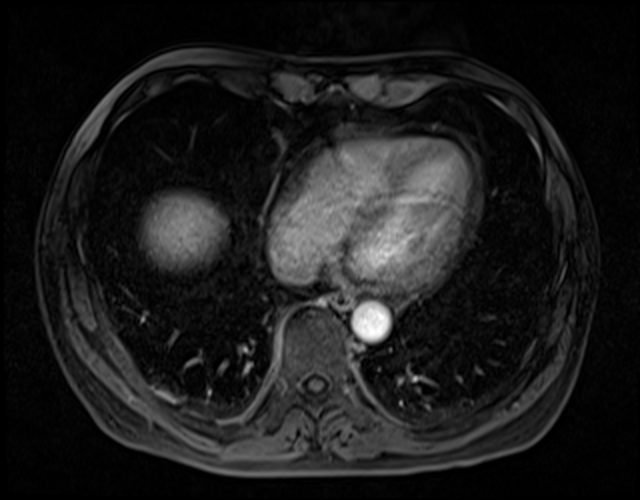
Gadoxetic acid (Gd-EOB-DTPA) enhanced liver MRI, hepatobiliary phase, transverse slice.
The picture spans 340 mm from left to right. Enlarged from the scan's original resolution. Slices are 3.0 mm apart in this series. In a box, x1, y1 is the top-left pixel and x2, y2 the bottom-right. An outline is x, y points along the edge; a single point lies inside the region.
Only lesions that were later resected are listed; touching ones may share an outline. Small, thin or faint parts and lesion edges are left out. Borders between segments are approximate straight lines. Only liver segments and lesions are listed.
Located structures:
- Couinaud segment VIII: x1=150 y1=196 x2=221 y2=253
This slice passes through no resected lesion.